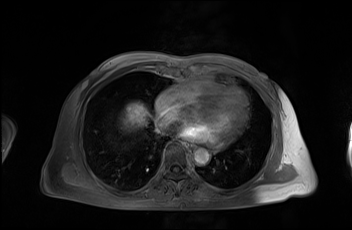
Liver MRI in the hepatobiliary phase after gadoxetic acid: 8 axial slices through the liver, ordered from head to feet.
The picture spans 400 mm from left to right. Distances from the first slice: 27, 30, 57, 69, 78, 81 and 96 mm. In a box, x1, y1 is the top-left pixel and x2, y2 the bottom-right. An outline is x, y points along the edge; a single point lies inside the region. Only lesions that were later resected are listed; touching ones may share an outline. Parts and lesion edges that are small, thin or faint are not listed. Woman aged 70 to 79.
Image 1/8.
Cuts the liver.
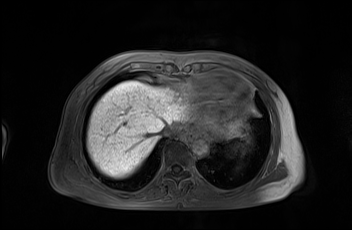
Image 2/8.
Cuts the liver.
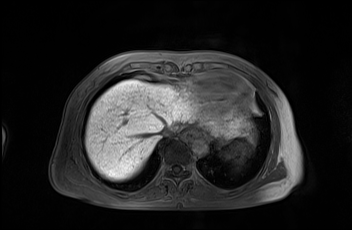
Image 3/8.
Cuts the liver.
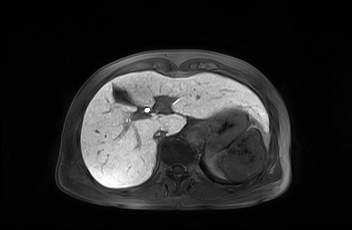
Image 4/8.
Cuts the liver.
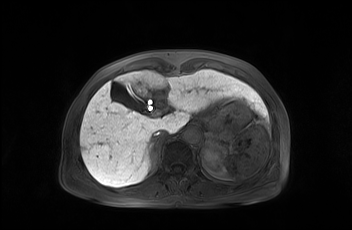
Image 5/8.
Cuts the liver. Liver lesion at x1=81 y1=145 x2=86 y2=149, 7 mm across on this slice, hypointense relative to the liver.
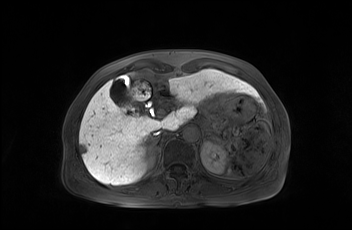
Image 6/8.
Cuts the liver. Liver lesion at x1=79 y1=143 x2=87 y2=153, 13 mm across on this slice, hypointense to the surrounding liver.
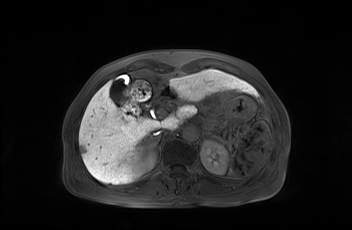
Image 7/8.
Cuts the liver. Liver lesion at x1=79 y1=144 x2=86 y2=153, measuring 11 mm on this slice, hypointense to the surrounding liver.
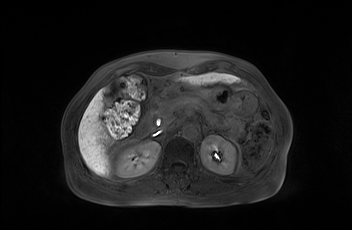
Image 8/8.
Cuts the liver.
Impression: liver lesion, up to 13 mm across; later resected. Histology of the resected specimen: hepatocellular carcinoma. Pathology of the surrounding liver: fibrosis or cirrhosis.